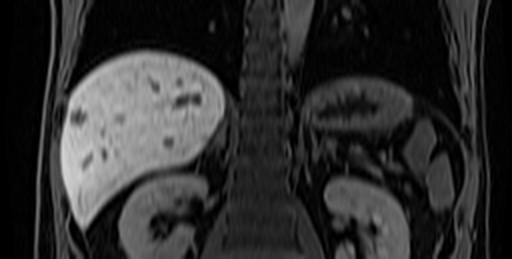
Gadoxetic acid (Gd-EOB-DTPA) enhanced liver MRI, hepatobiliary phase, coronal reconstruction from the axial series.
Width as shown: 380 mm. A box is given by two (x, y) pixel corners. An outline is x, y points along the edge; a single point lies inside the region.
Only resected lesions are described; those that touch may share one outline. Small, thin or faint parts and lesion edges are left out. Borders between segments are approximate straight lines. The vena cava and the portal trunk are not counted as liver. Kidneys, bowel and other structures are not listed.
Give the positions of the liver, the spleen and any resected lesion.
The liver is seen at outline (138, 49) (185, 57) (207, 69) (221, 86) (223, 112) (194, 157) (180, 165) (161, 165) (158, 169) (139, 173) (117, 189) (86, 226) (79, 226) (62, 172) (62, 138) (70, 98) (80, 82) (98, 65) (104, 65) (112, 57) (122, 57) (124, 53) (136, 53). The spleen lies at outline (421, 121) (429, 126) (433, 134) (433, 148) (427, 160) (432, 162) (435, 158) (446, 158) (449, 163) (453, 197) (443, 205) (432, 201) (426, 179) (420, 169) (414, 168) (408, 152) (414, 130). The liver lesion is seen at outline (75, 105) (80, 105) (85, 110) (83, 128) (70, 128) (70, 114), in S8, partly also S5, longest diameter 19 mm here, darker than the surrounding parenchyma.